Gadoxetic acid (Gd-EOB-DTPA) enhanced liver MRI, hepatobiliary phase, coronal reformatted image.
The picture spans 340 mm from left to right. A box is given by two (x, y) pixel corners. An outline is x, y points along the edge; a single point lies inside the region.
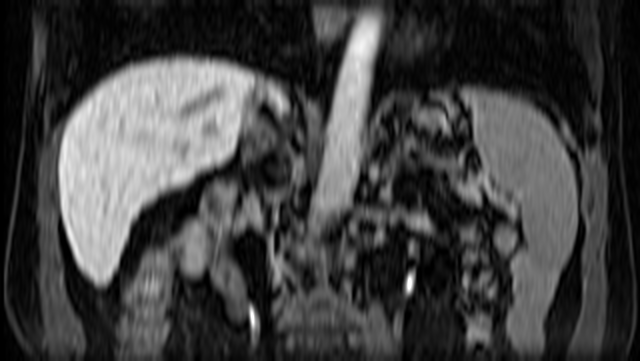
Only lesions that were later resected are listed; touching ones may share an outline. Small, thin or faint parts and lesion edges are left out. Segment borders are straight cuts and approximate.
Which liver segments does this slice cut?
Segments VI, VII and VIII.
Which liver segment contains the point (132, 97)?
Segment VIII (right anterior section, superior).